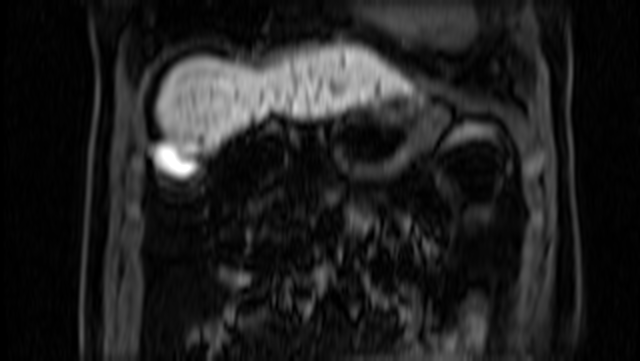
Gd-EOB-DTPA MRI, hepatobiliary phase, before liver resection, coronal reformat.
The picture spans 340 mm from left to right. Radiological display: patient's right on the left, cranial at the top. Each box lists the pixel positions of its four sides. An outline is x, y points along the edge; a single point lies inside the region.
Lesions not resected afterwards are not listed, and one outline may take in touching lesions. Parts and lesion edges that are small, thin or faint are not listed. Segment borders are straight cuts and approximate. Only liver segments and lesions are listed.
{"segment II": "(350, 77)", "segment IV": "(206, 104)"}
This slice passes through no resected lesion.